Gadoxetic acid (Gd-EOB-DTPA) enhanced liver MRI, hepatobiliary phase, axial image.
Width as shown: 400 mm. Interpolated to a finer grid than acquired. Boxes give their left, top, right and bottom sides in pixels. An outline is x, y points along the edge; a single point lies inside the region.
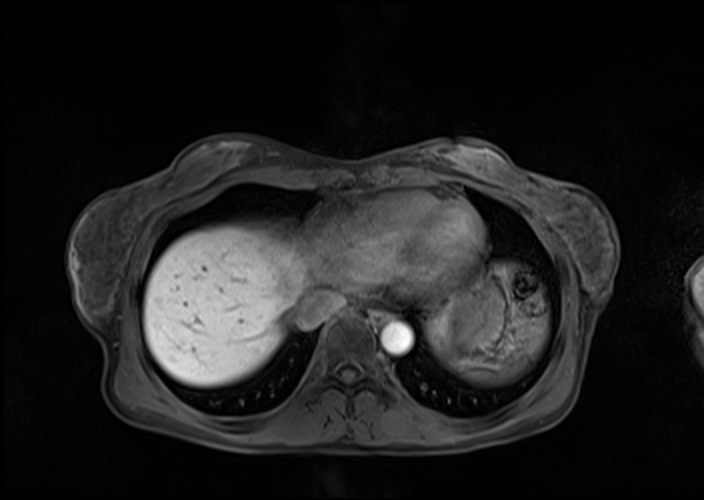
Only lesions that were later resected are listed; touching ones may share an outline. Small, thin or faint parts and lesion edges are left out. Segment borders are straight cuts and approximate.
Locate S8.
Outline (152, 274) (158, 278) (299, 301) (275, 325) (164, 369) (152, 355) (144, 335) (144, 292).
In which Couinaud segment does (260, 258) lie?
S4.
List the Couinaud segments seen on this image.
S4, S7 and S8.
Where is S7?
Outline (272, 326) (281, 328) (281, 339) (273, 351) (259, 365) (252, 367) (251, 371) (233, 381) (215, 385) (188, 385) (168, 373) (168, 368) (176, 364) (187, 362).